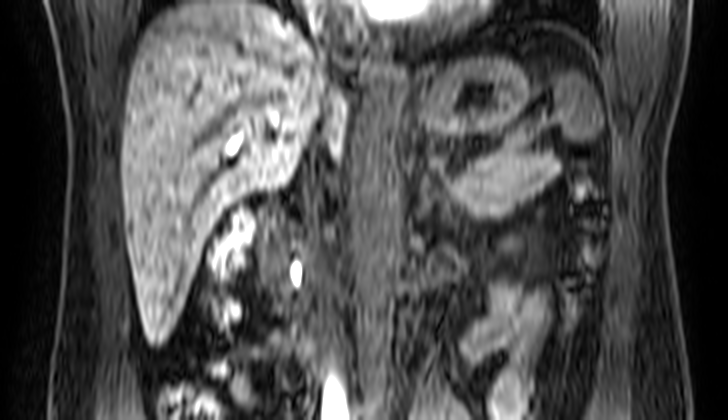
Hepatobiliary-phase MRI of the liver with Gd-EOB-DTPA, coronal reconstruction from the axial series.
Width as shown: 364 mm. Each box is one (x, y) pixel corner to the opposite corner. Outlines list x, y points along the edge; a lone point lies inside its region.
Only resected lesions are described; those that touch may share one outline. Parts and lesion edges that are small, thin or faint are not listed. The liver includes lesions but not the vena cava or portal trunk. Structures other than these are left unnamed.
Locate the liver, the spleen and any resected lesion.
The liver is seen at outline 182,0 255,0 262,4 303,41 321,81 321,90 317,110 287,178 274,187 251,187 221,209 201,245 173,326 160,343 151,343 138,306 128,250 122,145 132,69 144,37 157,20 and outline 337,96 340,96 347,105 343,150 340,155 334,154 330,146 330,137 328,134 328,121 332,114 332,105. The spleen is seen at outline 563,72 582,72 595,89 601,109 601,130 592,139 573,139 562,130 556,110 556,81.